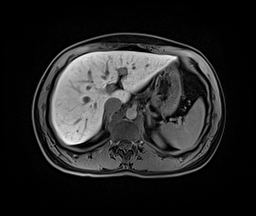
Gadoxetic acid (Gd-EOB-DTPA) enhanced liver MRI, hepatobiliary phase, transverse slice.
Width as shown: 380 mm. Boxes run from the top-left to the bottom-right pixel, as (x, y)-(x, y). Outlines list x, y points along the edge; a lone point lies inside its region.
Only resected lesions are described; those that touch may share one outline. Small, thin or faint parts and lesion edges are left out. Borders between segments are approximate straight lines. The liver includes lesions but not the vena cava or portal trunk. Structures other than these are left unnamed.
The liver lies at outline (106, 51) (134, 51) (157, 55) (169, 55) (174, 56) (175, 58) (154, 73) (140, 87) (131, 91) (129, 93) (129, 97) (126, 101) (123, 102) (116, 97) (110, 96) (103, 104) (100, 126) (95, 133) (81, 142) (71, 144) (66, 143) (58, 135) (52, 120) (52, 99) (58, 81) (68, 65) (75, 59) (89, 53). The spleen is seen at outline (199, 98) (202, 99) (203, 103) (203, 123) (201, 126) (199, 134) (196, 138) (196, 141) (190, 147) (175, 147) (168, 142) (160, 132) (160, 127) (168, 123) (182, 125) (186, 117) (191, 110) (193, 104).